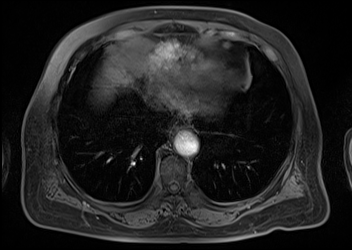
Gd-EOB-DTPA MRI, hepatobiliary phase, before liver resection: 6 axial images, cranial to caudal.
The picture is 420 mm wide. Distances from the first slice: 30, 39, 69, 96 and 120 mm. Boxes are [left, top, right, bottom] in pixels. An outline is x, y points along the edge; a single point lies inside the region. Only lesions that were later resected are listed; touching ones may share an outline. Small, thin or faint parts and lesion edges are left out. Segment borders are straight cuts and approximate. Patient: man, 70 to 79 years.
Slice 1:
Cuts segment 2.
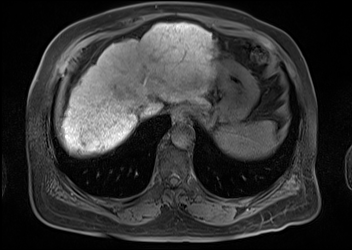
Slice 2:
Cuts the liver. Focal liver lesion at [79, 131, 99, 151], 26 mm across on this slice.
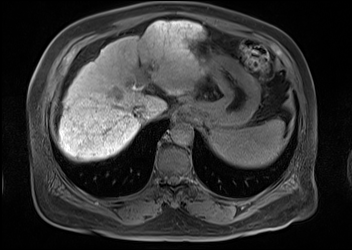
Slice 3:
Cuts the liver.
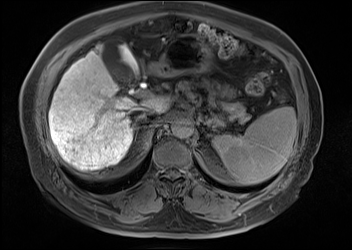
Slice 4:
Cuts the liver.
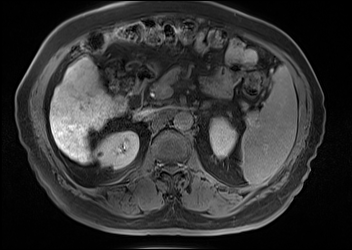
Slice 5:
Cuts the liver.
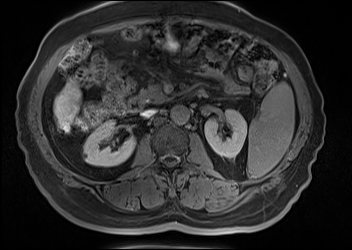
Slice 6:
Cuts the liver.
Impression: focal liver lesion, up to 26 mm across; later resected. Histology of the resected specimen: hepatocellular carcinoma. Non-tumoral liver on pathology: fibrosis or cirrhosis.